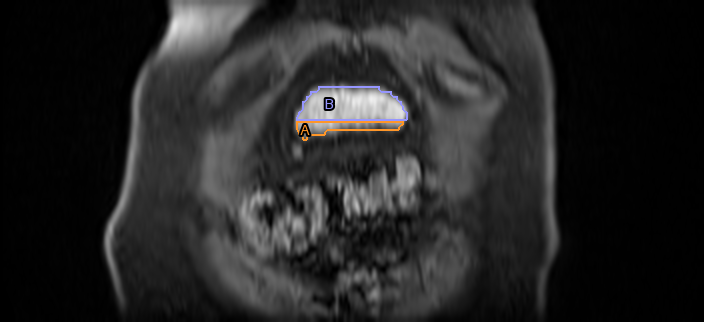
Gadoxetic acid (Gd-EOB-DTPA) enhanced liver MRI, hepatobiliary phase, coronal reconstruction from the axial series, with lettered outlines.
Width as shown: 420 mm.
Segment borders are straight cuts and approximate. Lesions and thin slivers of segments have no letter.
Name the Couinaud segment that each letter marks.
A: segment III (left lateral section, inferior)
B: segment II (left lateral section, superior)